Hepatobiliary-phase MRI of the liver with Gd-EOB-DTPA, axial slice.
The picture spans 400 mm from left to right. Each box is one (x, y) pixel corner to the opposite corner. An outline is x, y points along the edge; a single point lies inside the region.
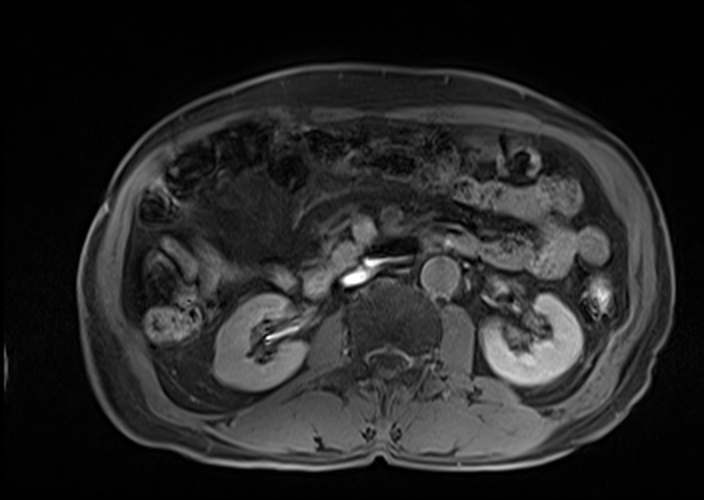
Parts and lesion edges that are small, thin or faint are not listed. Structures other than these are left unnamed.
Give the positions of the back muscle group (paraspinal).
The right back muscle group (paraspinal) occupies (228, 390) to (375, 451). The left back muscle group (paraspinal) occupies (390, 394) to (541, 453).